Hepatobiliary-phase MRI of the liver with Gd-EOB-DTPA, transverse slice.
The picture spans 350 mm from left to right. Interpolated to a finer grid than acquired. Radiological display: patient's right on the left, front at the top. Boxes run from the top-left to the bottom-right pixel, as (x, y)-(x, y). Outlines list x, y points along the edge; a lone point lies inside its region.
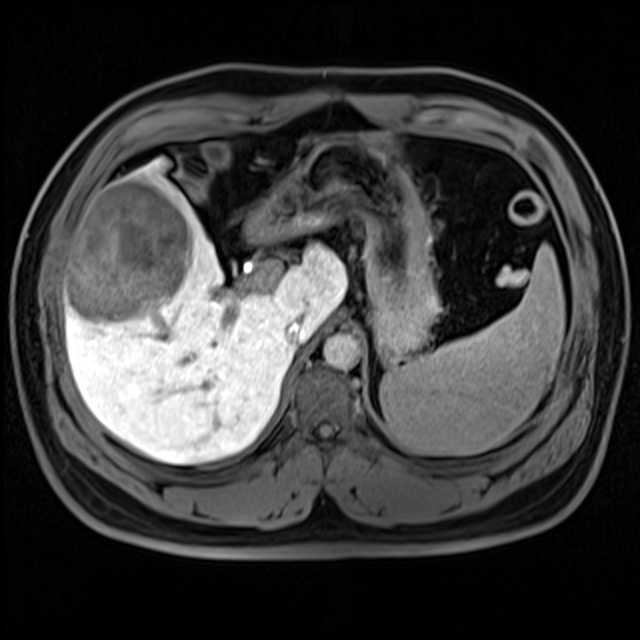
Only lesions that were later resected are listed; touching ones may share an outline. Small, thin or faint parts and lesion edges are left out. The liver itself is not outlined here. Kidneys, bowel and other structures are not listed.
Spleen: outline (542, 248) (551, 252) (555, 262) (561, 333) (555, 365) (533, 407) (485, 449) (473, 453) (412, 449) (388, 423) (380, 386) (394, 370) (471, 340) (496, 322) (507, 320) (522, 305) (536, 277). The focal liver lesion is seen at (66, 174)-(193, 323), measuring 86 mm on this slice.